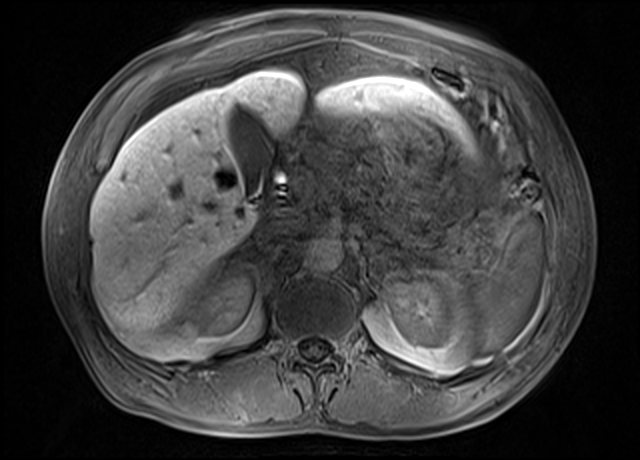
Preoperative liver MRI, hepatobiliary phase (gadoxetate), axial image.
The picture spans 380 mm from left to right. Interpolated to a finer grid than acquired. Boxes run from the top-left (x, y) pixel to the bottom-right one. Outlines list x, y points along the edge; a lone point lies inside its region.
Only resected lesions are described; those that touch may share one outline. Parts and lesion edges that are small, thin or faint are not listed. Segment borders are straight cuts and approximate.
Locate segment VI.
Outline 104,178 123,180 152,192 181,196 255,218 253,227 220,253 191,284 169,317 149,331 112,327 96,299 90,210.
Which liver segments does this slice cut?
Segments III, IV, V and VI.
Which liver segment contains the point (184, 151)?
Segment V.
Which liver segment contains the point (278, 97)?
Segment IV.